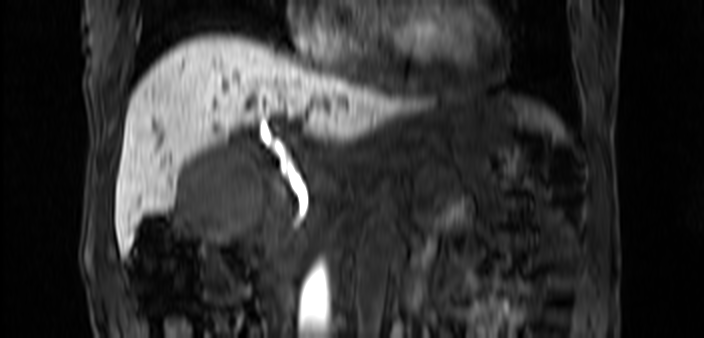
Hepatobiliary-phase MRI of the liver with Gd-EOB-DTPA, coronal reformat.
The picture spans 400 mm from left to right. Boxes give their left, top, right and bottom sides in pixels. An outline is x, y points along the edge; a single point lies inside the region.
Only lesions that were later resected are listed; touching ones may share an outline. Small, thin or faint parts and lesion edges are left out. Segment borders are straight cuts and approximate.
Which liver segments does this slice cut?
Segments II, III, IV, V and VIII.
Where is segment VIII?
left=122, top=32, right=261, bottom=142.
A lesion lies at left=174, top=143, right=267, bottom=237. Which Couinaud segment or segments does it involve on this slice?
Segment V.
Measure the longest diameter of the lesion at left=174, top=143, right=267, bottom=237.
About 60 mm.
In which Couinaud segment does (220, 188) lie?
Segment V.
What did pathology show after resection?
Hepatocellular carcinoma.